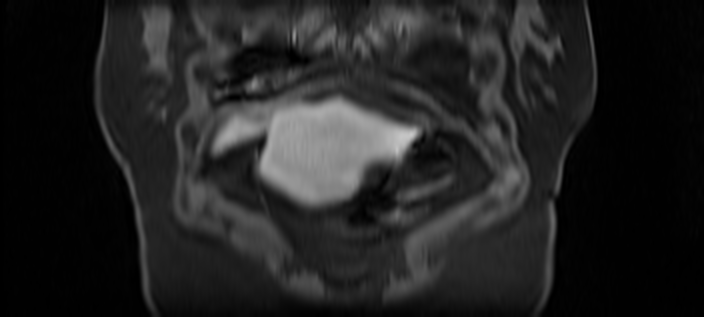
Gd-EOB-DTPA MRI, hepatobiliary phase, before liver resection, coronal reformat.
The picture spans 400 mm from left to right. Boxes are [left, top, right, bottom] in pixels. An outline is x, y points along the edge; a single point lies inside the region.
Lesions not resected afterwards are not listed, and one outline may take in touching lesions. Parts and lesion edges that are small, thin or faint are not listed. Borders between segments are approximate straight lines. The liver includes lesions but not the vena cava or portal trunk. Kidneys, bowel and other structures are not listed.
Located structures:
- Liver: point (237, 129) and box [260, 100, 419, 205]